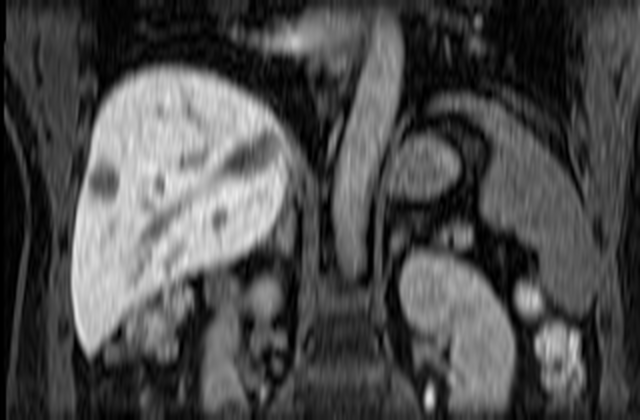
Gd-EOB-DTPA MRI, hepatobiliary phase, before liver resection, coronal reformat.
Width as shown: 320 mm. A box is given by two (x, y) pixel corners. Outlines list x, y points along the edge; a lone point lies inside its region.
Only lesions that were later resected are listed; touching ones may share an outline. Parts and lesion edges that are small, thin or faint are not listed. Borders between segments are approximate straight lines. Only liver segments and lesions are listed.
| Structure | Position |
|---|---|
| segment 5 | outline (78, 210) (237, 210) (237, 215) (228, 258) (221, 258) (218, 265) (195, 265) (192, 272) (179, 272) (142, 300) (133, 300) (109, 334) (95, 344) (93, 355) (87, 356) (72, 299) |
| segment 6 | outline (241, 209) (275, 210) (275, 215) (264, 237) (257, 237) (255, 243) (249, 246) (249, 250) (241, 251) (238, 258) (231, 258) (234, 225) (238, 210) |
| segment 7 | outline (217, 77) (232, 84) (235, 91) (244, 91) (257, 105) (264, 105) (275, 120) (277, 145) (285, 162) (278, 209) (242, 208) (240, 155) (234, 152) (224, 131) (226, 120) (220, 110) |
| segment 8 | outline (165, 63) (174, 63) (177, 70) (204, 70) (207, 77) (215, 78) (219, 110) (225, 120) (223, 131) (233, 152) (239, 155) (241, 208) (78, 209) (90, 166) (94, 127) (106, 99) (127, 77) (136, 77) (139, 70) (162, 70) |
| liver lesion | outline (99, 147) (112, 147) (113, 159) (121, 162) (119, 194) (112, 209) (89, 209) (86, 201) (88, 169) (94, 166); in segment 8; 33 mm across on this slice; hypointense relative to the liver |